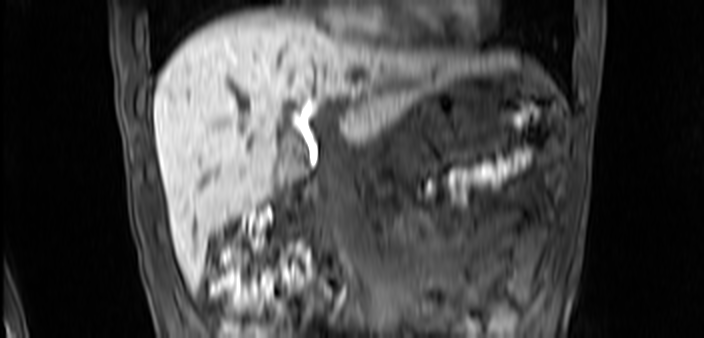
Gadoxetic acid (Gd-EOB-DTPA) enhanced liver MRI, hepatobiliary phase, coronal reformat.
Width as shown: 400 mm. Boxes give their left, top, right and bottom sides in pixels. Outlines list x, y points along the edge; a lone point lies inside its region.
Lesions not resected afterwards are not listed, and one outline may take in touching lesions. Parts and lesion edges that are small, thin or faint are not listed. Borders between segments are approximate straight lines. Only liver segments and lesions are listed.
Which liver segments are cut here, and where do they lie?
S2: outline (346, 42) (360, 42) (363, 48) (437, 48) (439, 58) (458, 58) (464, 48) (477, 48) (479, 53) (522, 53) (537, 61) (525, 62) (510, 73) (461, 73) (434, 94) (415, 99) (398, 121) (338, 120) (338, 107) (350, 83). S3 lies at outline (337, 121) (396, 121) (397, 125) (387, 126) (385, 135) (379, 136) (372, 147) (347, 147) (338, 135). S4 lies at outline (305, 37) (345, 38) (349, 83) (337, 107) (339, 114) (335, 125) (339, 130) (271, 131) (270, 128) (283, 116) (288, 116) (292, 109) (286, 91) (298, 72) (298, 54). S5 lies at outline (277, 147) (279, 151) (271, 165) (273, 194) (254, 210) (243, 210) (240, 216) (221, 221) (217, 230) (211, 233) (207, 239) (203, 278) (192, 299) (190, 286) (182, 278) (174, 252) (168, 196) (160, 178) (156, 148). S8 lies at outline (234, 11) (289, 11) (327, 33) (303, 38) (297, 72) (285, 91) (291, 109) (269, 128) (277, 146) (156, 147) (152, 101) (162, 64) (199, 26) (217, 16) (232, 16).
This slice passes through no resected lesion.